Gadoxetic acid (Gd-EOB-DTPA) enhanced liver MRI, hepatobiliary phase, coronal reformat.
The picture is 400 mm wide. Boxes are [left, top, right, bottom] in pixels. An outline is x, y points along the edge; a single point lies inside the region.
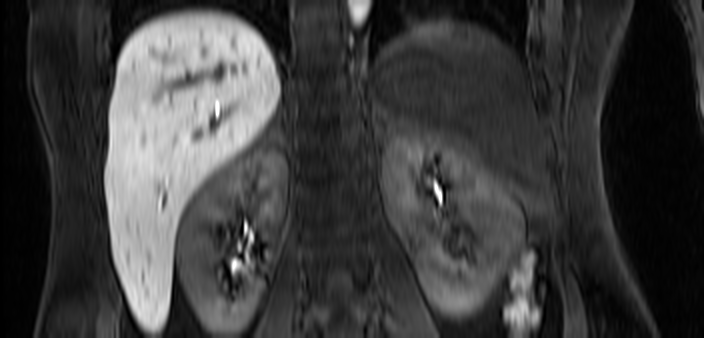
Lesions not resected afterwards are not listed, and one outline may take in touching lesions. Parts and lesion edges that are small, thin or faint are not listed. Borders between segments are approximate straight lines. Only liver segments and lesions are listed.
Couinaud segment V occupies [104, 127, 143, 321]. Couinaud segment VI: outline 140,127 259,127 244,147 233,152 231,157 225,157 205,175 179,212 173,239 169,304 157,337 150,337 140,321 140,207 144,204 144,196 140,194 140,186 144,183. Couinaud segment VII occupies [140, 11, 279, 126]. Couinaud segment VIII: outline 148,22 149,46 153,48 153,56 143,59 139,126 110,126 108,112 116,88 116,70 122,48 134,33 138,32 141,26 147,26.